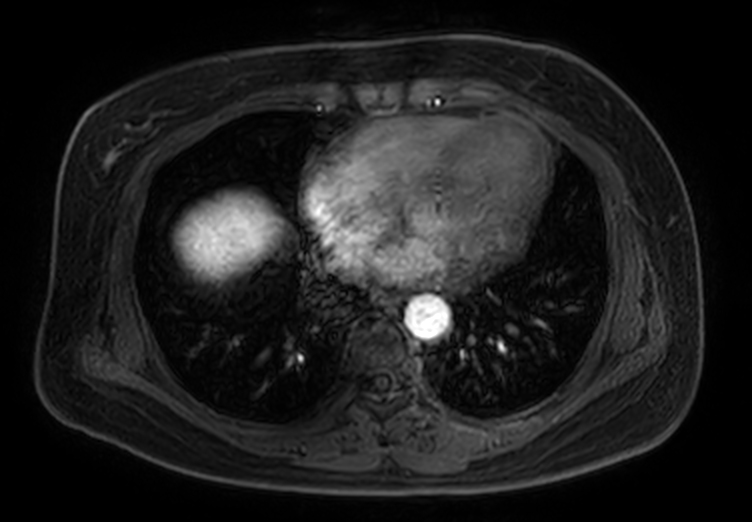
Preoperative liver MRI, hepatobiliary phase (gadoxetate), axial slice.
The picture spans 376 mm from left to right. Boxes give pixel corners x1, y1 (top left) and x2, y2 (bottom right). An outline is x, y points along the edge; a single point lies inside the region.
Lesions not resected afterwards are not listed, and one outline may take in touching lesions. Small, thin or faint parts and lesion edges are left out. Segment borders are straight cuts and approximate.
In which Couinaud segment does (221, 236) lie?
Segment VIII.
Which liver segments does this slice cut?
Segment VIII.